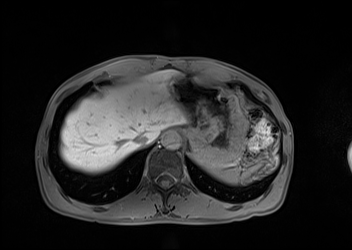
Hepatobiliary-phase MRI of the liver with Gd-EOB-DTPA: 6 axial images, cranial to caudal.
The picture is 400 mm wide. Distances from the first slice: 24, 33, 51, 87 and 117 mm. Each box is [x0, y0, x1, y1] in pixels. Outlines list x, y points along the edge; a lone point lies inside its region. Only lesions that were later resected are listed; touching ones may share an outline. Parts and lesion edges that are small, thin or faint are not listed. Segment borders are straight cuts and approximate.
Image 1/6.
Cuts segments 1, 2, 4, 7 and 8.
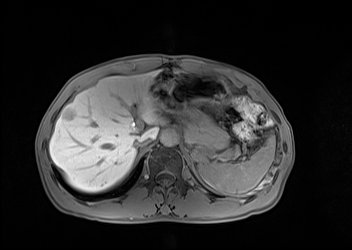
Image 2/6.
Cuts segments 1, 3, 4, 7 and 8. Focal liver lesion at [62, 107, 76, 121], in segment 8, longest diameter 18 mm here, hypointense to the surrounding liver.
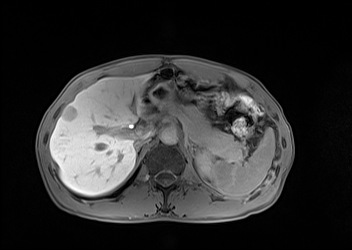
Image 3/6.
Cuts segments 3, 4, 5 and 6. Focal liver lesion at [62, 105, 77, 122], located in segment 5, 21 mm across on this slice, darker than the surrounding parenchyma.
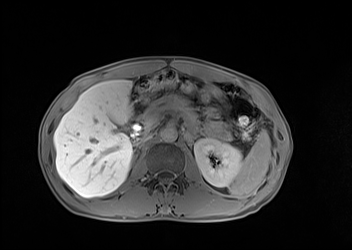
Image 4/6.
Cuts segments 4, 5 and 6.
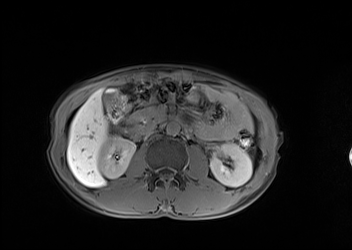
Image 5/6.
Cuts segments 5 and 6.
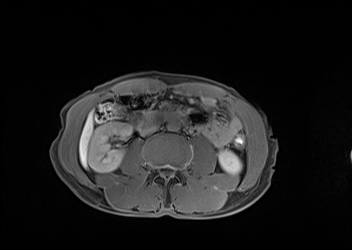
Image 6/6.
Cuts the liver.
Impression: focal liver lesion in segments 5 and 8, up to 21 mm across; later resected. Histology of the resected specimen: hepatocellular carcinoma. Pathology of the surrounding liver: fibrosis or cirrhosis.